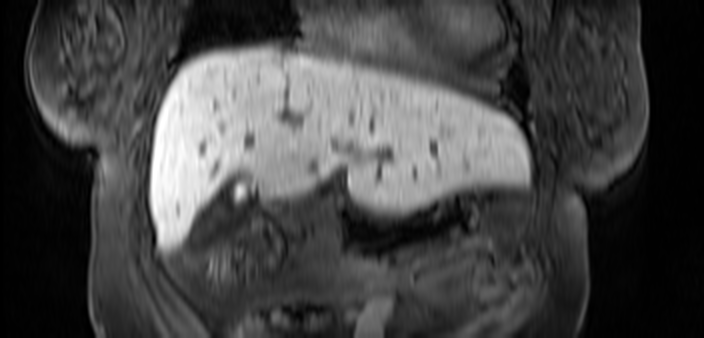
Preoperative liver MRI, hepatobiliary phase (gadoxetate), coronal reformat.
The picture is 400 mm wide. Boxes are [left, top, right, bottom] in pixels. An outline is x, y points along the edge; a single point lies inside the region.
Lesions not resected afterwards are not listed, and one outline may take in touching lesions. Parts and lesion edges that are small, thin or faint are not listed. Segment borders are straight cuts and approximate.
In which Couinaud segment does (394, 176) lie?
Segment III (left lateral section, inferior).
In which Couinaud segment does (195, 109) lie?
Segment VIII (right anterior section, superior).
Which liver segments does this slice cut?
Segments II, III, IV, V and VIII.
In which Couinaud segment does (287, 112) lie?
Segment IV (left medial section).